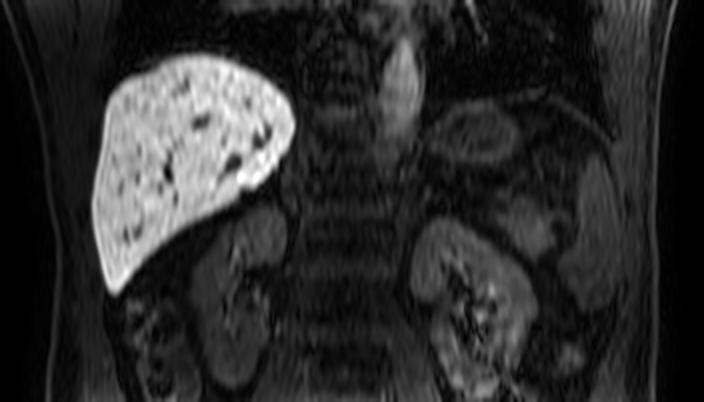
Gd-EOB-DTPA MRI, hepatobiliary phase, before liver resection, coronal reconstruction from the axial series.
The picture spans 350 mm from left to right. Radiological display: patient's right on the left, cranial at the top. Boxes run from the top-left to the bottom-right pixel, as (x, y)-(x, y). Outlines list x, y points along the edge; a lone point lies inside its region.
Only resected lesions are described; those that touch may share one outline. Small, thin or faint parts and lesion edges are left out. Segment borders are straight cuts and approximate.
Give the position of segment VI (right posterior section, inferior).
Outline (104, 133) (291, 135) (285, 151) (260, 184) (250, 192) (237, 192) (234, 204) (219, 204) (204, 216) (175, 228) (141, 258) (119, 292) (112, 292) (100, 260) (112, 256) (108, 137).
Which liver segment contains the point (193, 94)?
Segment VII (right posterior section, superior).
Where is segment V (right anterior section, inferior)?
Outline (104, 137) (107, 137) (107, 219) (111, 222) (111, 256) (100, 256) (92, 207).
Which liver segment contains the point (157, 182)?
Segment VI (right posterior section, inferior).
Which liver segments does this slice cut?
Segments V, VI and VII.